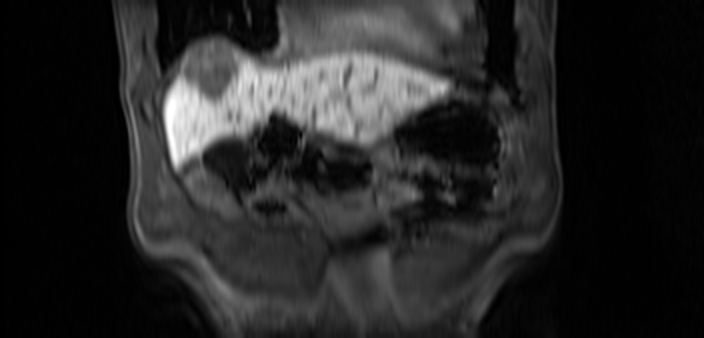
Hepatobiliary-phase MRI of the liver with Gd-EOB-DTPA, coronal reformatted image.
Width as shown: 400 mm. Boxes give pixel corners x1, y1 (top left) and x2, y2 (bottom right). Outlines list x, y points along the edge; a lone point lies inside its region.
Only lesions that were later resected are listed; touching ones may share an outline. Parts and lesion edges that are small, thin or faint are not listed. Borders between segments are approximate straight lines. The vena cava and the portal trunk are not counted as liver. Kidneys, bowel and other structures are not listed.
{"liver": "outline 201,42 226,42 259,69 282,69 315,53 382,53 444,79 445,93 409,110 372,142 311,131 273,110 242,136 217,136 199,149 201,157 175,163 166,101 192,48", "hepatic lesion": "outline 213,42 222,42 225,48 231,48 241,70 229,98 222,105 207,105 182,77 184,64 194,48 210,48; in S4; longest diameter 37 mm here; hypointense to the surrounding liver"}